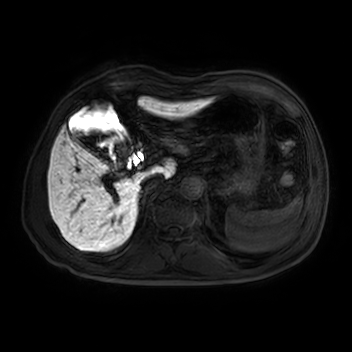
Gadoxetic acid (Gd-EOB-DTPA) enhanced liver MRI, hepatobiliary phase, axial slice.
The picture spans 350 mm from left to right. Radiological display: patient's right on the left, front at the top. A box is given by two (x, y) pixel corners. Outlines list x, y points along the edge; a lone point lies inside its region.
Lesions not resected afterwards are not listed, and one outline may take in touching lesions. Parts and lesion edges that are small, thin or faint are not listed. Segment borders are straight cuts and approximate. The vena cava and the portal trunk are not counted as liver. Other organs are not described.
The liver lies at box (48, 124)-(143, 250) and outline (143, 96) (148, 96) (159, 101) (170, 103) (190, 102) (202, 99) (206, 100) (209, 98) (211, 98) (213, 96) (215, 97) (212, 100) (210, 100) (207, 104) (191, 114) (179, 117) (173, 117) (154, 113) (141, 106) (138, 103) (138, 101) and box (151, 161)-(175, 178). The spleen lies at (225, 196)-(302, 249).